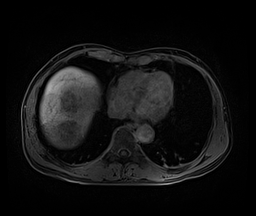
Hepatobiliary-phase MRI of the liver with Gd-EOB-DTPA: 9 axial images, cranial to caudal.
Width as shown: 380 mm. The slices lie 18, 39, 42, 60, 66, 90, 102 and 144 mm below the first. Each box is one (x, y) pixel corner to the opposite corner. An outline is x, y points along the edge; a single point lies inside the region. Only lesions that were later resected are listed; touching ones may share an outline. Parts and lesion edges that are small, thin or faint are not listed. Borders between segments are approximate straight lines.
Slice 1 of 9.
Cuts Couinaud segments VII and VIII. Liver lesion at (42, 121) to (82, 147) and (60, 84) to (98, 117), in Couinaud segments VII and VIII, 61 mm across on this slice (largest piece), hypointense relative to the liver.
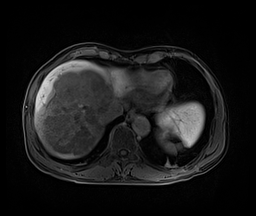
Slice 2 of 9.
Cuts the liver. Liver lesion at (41, 71) to (115, 154), measuring 133 mm on this slice, hypointense relative to the liver.
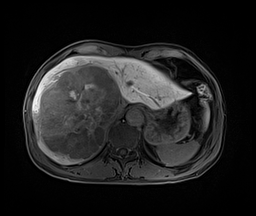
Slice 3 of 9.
Cuts the liver. Liver lesion at (41, 64) to (120, 159), measuring 146 mm on this slice, hypointense to the surrounding liver.
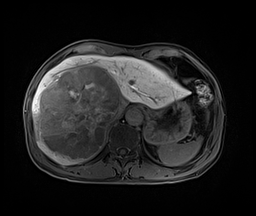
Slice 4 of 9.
Cuts the liver. Liver lesion at (40, 64) to (120, 161), measuring 150 mm on this slice, hypointense relative to the liver.
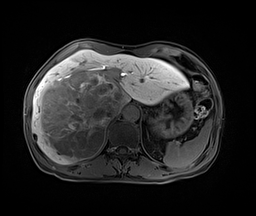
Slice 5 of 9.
Cuts the liver. Liver lesion at (41, 71) to (121, 158), longest diameter 136 mm here, darker than the surrounding parenchyma.
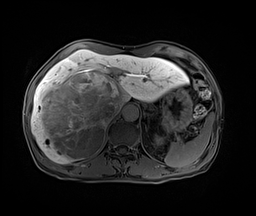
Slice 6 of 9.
Cuts the liver. Liver lesion at (46, 71) to (120, 158), longest diameter 138 mm here, hypointense to the surrounding liver.
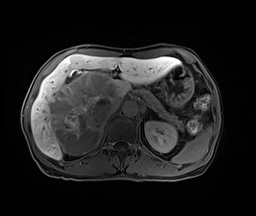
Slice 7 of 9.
Cuts the liver. Liver lesion at (49, 72) to (117, 155), 132 mm across on this slice, darker than the surrounding parenchyma.
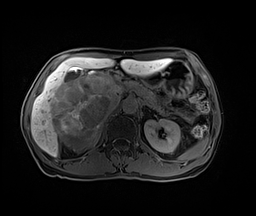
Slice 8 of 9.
Cuts the liver. Liver lesion at (51, 76) to (121, 150), measuring 120 mm on this slice, hypointense relative to the liver.
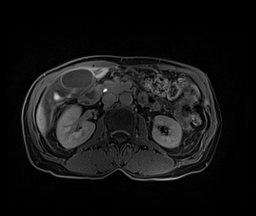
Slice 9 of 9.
Cuts Couinaud segment VI.
Impression: liver lesion, up to 150 mm across; later resected.